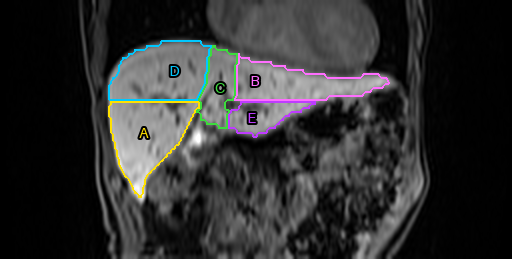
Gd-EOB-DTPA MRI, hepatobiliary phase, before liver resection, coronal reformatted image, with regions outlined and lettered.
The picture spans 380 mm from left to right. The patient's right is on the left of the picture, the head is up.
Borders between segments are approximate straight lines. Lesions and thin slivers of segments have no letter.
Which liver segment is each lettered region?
A: segment V
B: segment II
C: segment IV
D: segment VIII
E: segment III